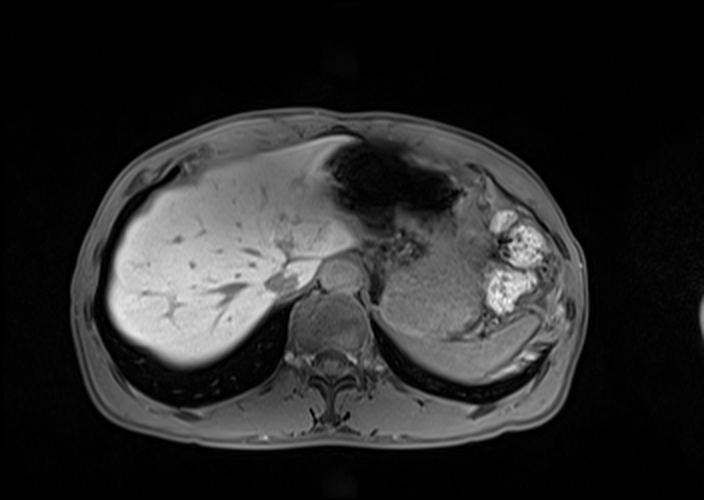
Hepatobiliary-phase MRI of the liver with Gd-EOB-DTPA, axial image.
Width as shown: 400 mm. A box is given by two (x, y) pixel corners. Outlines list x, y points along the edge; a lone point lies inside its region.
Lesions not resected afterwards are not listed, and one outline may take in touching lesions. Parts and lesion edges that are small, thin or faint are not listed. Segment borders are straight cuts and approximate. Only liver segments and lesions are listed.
Segment 1 lies at outline (292, 258) (317, 258) (319, 260) (319, 265) (313, 277) (307, 283) (300, 285) (295, 277) (288, 275) (282, 269) (282, 266). Segment 2: outline (330, 136) (347, 136) (351, 140) (334, 147) (323, 160) (321, 169) (325, 174) (325, 195) (333, 206) (335, 217) (351, 234) (353, 243) (323, 259) (292, 257) (292, 212) (282, 150). Segment 4 lies at outline (276, 150) (281, 150) (291, 212) (291, 257) (281, 267) (182, 189) (195, 184) (212, 168). Segment 7 occupies outline (248, 284) (265, 284) (273, 294) (273, 301) (233, 345) (203, 361) (178, 363) (166, 359) (124, 333) (114, 319) (122, 312). Segment 8: outline (174, 188) (181, 188) (195, 198) (275, 262) (279, 269) (265, 283) (224, 287) (112, 315) (110, 286) (116, 252) (124, 234) (132, 220) (147, 212) (162, 192).
No resected lesion lies on this slice.